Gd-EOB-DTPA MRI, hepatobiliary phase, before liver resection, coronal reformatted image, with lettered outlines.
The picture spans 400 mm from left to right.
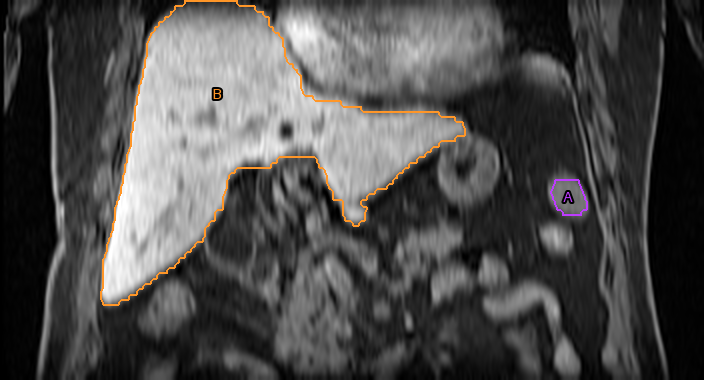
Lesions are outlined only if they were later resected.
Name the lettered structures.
A: spleen
B: liver